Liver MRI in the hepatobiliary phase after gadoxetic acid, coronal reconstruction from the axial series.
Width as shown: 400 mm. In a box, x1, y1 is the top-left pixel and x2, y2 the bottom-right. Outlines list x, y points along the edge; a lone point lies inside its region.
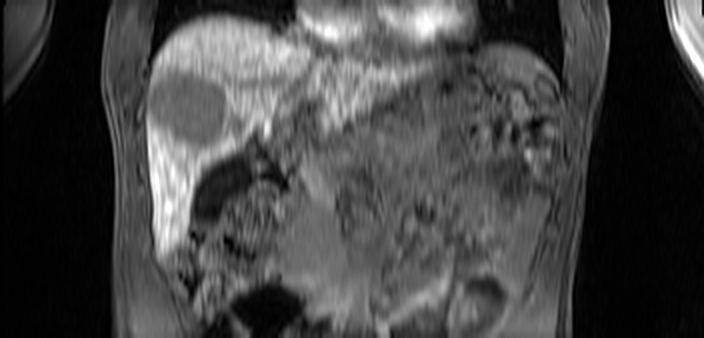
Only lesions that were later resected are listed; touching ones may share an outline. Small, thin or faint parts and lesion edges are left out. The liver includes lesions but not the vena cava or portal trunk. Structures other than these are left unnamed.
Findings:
- Liver: outline 203,16 258,21 279,42 303,48 313,63 424,63 425,72 395,83 375,96 370,110 357,110 328,131 318,120 316,99 257,120 248,142 238,142 201,170 183,241 168,258 157,258 148,162 154,64 169,37
- Lesion: x1=150 y1=63 x2=227 y2=147; longest diameter 54 mm here; darker than the surrounding parenchyma